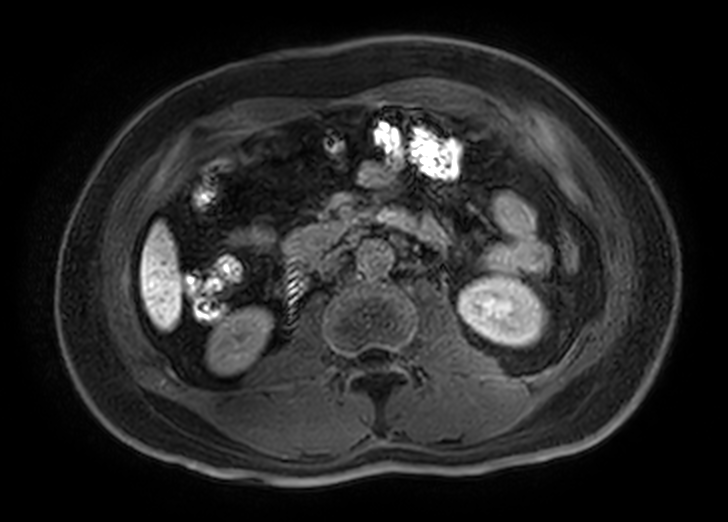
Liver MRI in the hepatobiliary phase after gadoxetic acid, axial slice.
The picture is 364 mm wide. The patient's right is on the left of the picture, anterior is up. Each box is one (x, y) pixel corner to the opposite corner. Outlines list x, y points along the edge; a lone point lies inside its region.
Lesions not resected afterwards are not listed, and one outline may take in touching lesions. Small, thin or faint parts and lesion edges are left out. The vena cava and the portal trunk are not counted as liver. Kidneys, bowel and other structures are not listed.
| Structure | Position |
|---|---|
| liver | outline 156,224 165,226 173,242 179,278 179,311 169,327 152,319 142,293 142,252 |
| right paraspinal musculature | outline 306,386 319,386 334,396 357,394 365,398 369,408 365,431 351,447 345,451 311,453 294,449 287,455 274,455 222,427 224,410 236,400 265,398 |
| left paraspinal musculature | outline 432,380 465,380 474,386 483,386 488,380 515,380 529,392 529,409 521,421 479,441 462,441 465,435 450,435 418,443 405,431 390,429 384,400 400,390 421,390 |